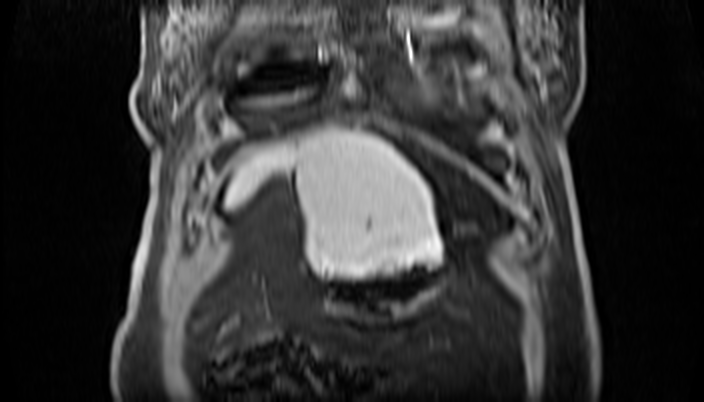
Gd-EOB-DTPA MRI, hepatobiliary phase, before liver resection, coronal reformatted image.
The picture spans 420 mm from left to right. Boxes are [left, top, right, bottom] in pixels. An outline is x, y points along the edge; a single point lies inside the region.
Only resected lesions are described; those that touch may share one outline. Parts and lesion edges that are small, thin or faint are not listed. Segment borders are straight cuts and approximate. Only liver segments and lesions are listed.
Segment II: (342, 153). Segment III: (353, 223). Segment IV lies at (287, 157).
This slice passes through no resected lesion.